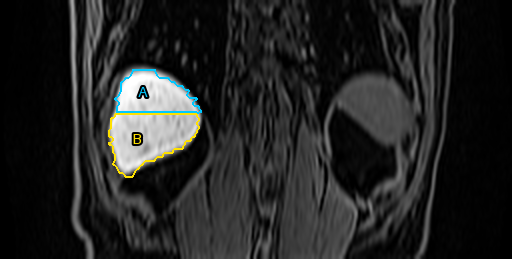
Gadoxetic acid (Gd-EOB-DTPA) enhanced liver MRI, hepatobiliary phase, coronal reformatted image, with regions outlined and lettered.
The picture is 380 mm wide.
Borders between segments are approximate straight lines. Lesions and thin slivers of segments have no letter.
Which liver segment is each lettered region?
A: S7
B: S6